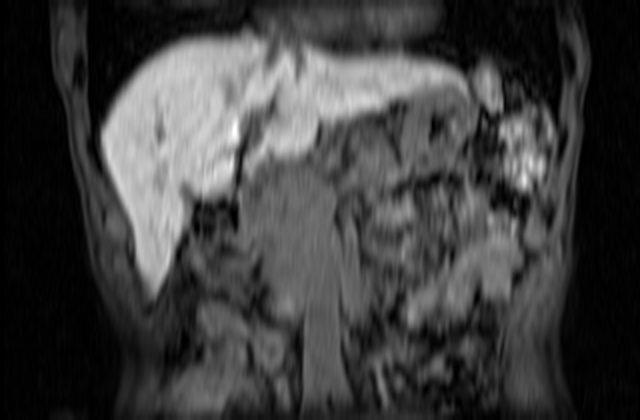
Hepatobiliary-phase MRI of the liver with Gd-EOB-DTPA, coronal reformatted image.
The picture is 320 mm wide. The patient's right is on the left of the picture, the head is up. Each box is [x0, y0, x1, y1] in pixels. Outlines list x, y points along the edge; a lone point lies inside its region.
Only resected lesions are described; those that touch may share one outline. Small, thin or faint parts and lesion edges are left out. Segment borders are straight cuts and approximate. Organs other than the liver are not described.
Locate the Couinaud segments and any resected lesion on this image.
Segment I: outline 298,112 311,112 315,120 317,145 311,148 310,153 303,153 300,160 277,160 270,148 276,145 282,127 288,126 291,119 296,119. Segment II is seen at [270, 42, 465, 112]. Segment III: outline 270,112 296,112 297,117 291,118 288,125 281,127 275,145 269,148 273,159 267,160 265,166 259,169 258,174 245,174 242,162 250,159 254,147 258,145 260,134 264,131 and box [312, 112, 357, 125]. Segment IV lies at outline 231,42 267,43 275,57 273,103 257,145 237,146 229,180 222,188 205,188 216,152 210,145 214,138 212,120 220,110 218,99 224,71 230,68. Segment V lies at outline 102,140 209,140 215,148 203,187 187,190 189,222 179,232 169,271 163,274 159,292 153,293 150,300 146,281 136,264 136,239 128,211 110,173. Segment VIII lies at [102, 35, 229, 139].
No resected lesion lies on this slice.